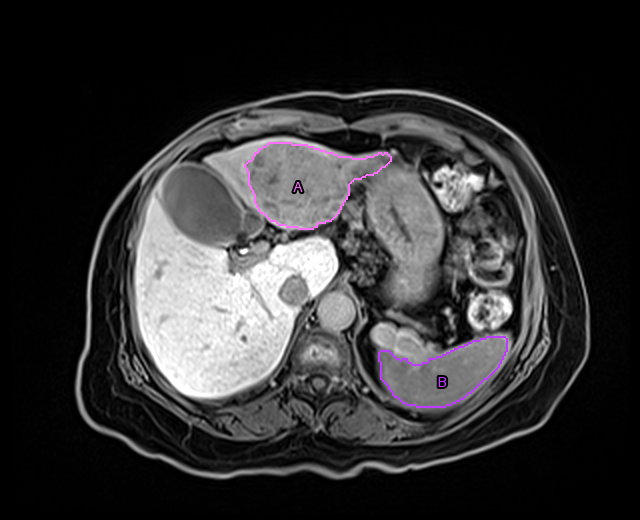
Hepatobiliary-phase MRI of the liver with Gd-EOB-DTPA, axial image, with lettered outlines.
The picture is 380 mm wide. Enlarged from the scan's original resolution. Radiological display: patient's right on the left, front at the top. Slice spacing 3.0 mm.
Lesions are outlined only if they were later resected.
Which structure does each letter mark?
A: lesion (later resected)
B: spleen